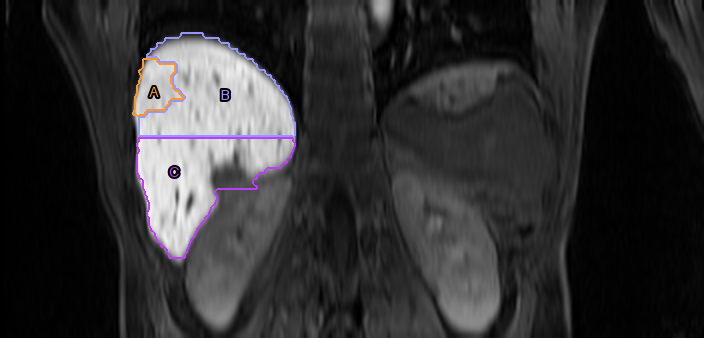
Liver MRI in the hepatobiliary phase after gadoxetic acid, coronal reformat, with lettered outlines.
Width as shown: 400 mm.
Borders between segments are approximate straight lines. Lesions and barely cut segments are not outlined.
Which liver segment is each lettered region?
A: segment VIII
B: segment VII
C: segment VI